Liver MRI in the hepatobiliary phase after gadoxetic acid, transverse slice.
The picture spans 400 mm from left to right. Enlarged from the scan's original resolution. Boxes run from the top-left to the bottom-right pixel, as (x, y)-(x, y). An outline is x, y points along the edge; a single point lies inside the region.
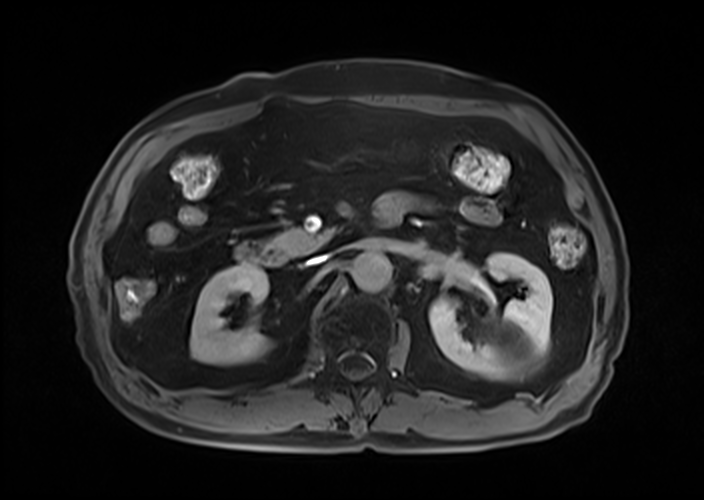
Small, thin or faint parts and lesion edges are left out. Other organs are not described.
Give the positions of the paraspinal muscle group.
Right paraspinal muscle group: (184, 382)-(349, 431). The left paraspinal muscle group is seen at (362, 392)-(533, 435).